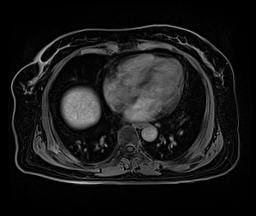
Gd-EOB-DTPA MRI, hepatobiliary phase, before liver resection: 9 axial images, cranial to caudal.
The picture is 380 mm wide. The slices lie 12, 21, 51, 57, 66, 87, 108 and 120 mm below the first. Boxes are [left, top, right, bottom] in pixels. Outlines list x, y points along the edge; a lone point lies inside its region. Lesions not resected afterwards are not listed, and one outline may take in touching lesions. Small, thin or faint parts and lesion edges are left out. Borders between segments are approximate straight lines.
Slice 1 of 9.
Shows Couinaud segments IV and VIII.
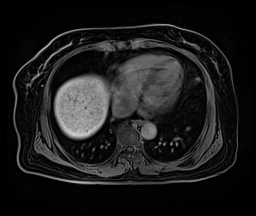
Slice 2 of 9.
Shows Couinaud segments IV, VII and VIII.
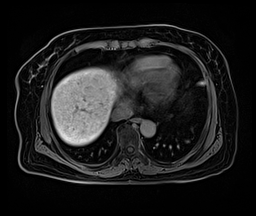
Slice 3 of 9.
Shows Couinaud segments II, IV, VII and VIII.
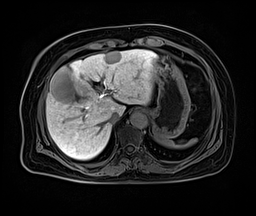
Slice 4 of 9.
Shows Couinaud segments I, III, IV, VII and VIII. Focal liver lesion at [104, 51, 121, 63], located in Couinaud segment III, 28 mm across on this slice, darker than the surrounding parenchyma.
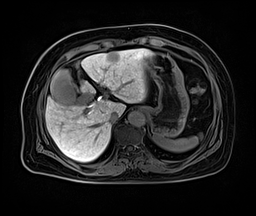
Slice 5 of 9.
Shows Couinaud segments I, III, IV, V and VI. Focal liver lesion at [106, 52, 119, 62], located in Couinaud segment III, longest diameter 21 mm here, hypointense to the surrounding liver.
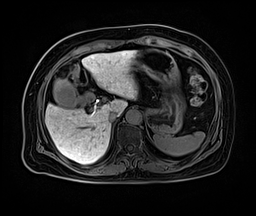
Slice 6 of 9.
Shows Couinaud segments I, III, V and VI.
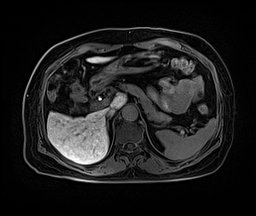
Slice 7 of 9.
Shows Couinaud segments I, III, V and VI.
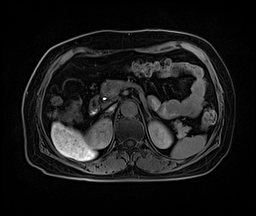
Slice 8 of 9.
Shows the liver.
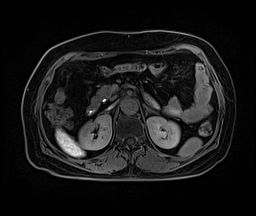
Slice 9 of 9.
Shows the liver.
Impression: focal liver lesion in Couinaud segments II and III, up to 29 mm across; later resected. Pathology after resection: liver fibrosis. Pathology of the surrounding liver: fibrosis or cirrhosis.